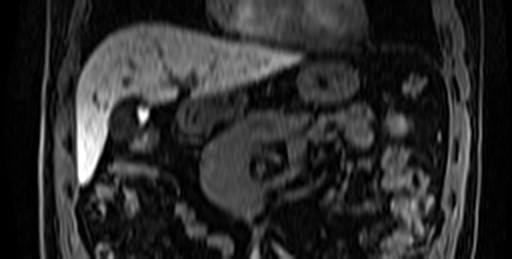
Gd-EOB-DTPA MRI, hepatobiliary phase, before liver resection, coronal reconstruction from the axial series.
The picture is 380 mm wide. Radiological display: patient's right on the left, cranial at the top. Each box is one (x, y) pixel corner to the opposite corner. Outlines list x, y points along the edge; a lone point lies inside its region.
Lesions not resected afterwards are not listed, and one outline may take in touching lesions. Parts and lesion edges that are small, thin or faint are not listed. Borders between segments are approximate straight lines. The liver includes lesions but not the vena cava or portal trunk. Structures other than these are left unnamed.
The liver is seen at outline 131,24 174,24 202,32 212,40 285,49 299,53 299,59 248,84 206,96 192,95 198,87 194,76 177,80 175,99 163,104 150,104 142,96 121,96 111,106 103,148 91,176 81,181 76,94 82,69 107,36.